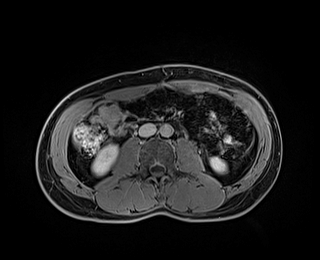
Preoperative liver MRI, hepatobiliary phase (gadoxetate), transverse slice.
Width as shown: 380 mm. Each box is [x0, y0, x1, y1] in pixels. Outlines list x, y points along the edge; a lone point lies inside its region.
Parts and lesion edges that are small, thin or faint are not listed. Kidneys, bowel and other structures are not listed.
Right paraspinal muscle group (erector spinae): outline 134,182 137,182 141,189 146,185 154,187 155,203 148,209 135,209 130,210 129,212 118,212 104,208 98,201 98,195 100,193 125,189 131,186. The left paraspinal muscle group (erector spinae) lies at outline 181,180 184,180 187,183 197,187 223,190 223,199 217,206 211,209 196,209 192,207 179,209 170,205 168,203 166,186 169,184 176,185.